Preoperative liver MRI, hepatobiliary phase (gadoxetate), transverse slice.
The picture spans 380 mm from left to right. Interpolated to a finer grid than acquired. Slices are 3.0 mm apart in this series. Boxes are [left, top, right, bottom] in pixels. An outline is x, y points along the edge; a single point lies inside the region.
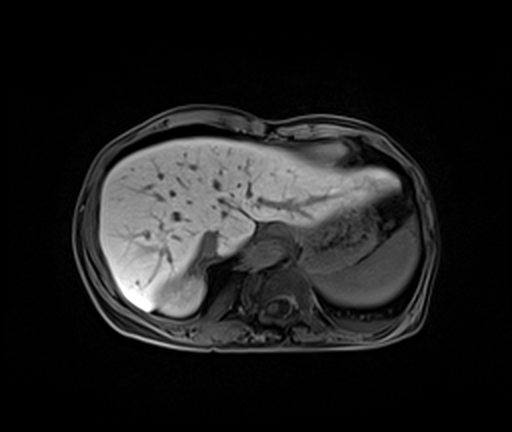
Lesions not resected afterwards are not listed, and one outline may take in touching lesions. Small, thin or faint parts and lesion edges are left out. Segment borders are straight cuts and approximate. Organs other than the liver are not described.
Segment I lies at (233, 229). Segment II: (274, 185). Segment IV lies at (214, 155). Segment VII lies at (147, 246). Segment VIII lies at (168, 173).
This slice passes through no resected lesion.